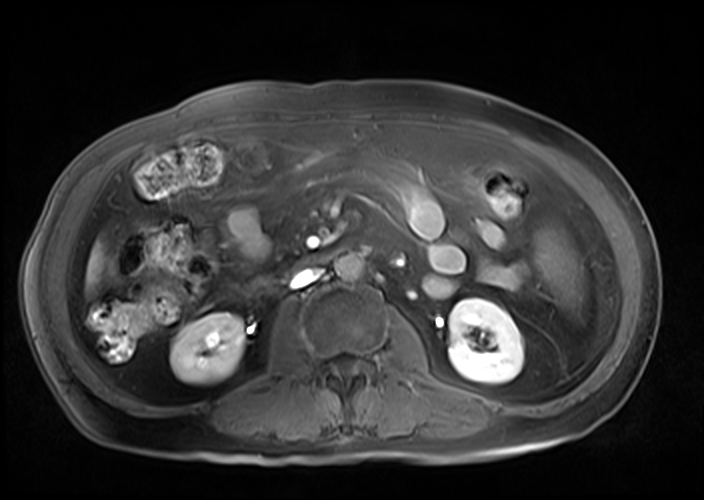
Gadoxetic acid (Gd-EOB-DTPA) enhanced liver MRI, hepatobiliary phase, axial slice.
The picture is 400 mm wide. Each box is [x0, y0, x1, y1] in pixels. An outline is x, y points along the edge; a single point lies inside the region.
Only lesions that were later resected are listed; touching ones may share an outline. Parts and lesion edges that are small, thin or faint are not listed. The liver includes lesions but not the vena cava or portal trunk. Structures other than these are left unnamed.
Liver: outline 96,242 101,244 101,259 103,260 103,269 101,270 101,275 91,285 86,285 84,283 84,278 86,277 86,268 88,267 88,262 90,261 88,259 88,254. Spleen: outline 550,232 565,234 579,256 583,268 583,287 581,291 585,296 583,303 579,305 572,305 564,301 556,291 552,280 546,277 536,265 538,242 542,236. The right paraspinal musculature lies at outline 280,378 289,378 290,386 315,384 335,392 339,402 335,423 324,423 315,437 238,433 216,423 214,408 228,396 269,390. The left paraspinal musculature occupies outline 386,380 408,388 427,388 437,390 438,394 463,396 479,404 487,419 465,437 424,435 421,425 407,433 380,435 371,425 358,421 356,396 362,388 379,386.